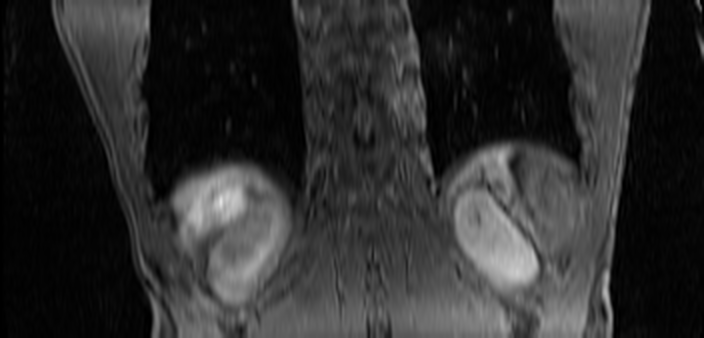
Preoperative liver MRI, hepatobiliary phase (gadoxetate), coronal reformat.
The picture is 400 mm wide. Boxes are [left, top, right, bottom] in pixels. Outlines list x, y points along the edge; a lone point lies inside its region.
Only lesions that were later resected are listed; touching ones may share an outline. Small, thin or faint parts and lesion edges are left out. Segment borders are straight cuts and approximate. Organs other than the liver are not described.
Segment VI lies at outline 189,184 277,185 277,188 275,194 265,194 256,205 241,210 230,221 217,221 204,237 195,237 189,242 176,230 186,212 170,204 176,199 176,191. Segment VII: [190, 164, 277, 184].
No resected lesion lies on this slice.